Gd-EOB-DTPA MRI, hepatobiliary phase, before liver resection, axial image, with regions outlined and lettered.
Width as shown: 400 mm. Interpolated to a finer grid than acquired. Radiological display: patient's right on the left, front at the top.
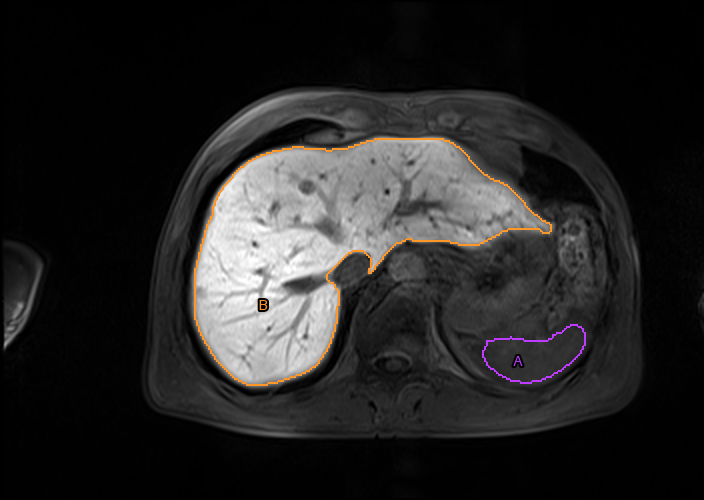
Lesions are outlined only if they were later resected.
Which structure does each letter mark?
A: spleen
B: liver